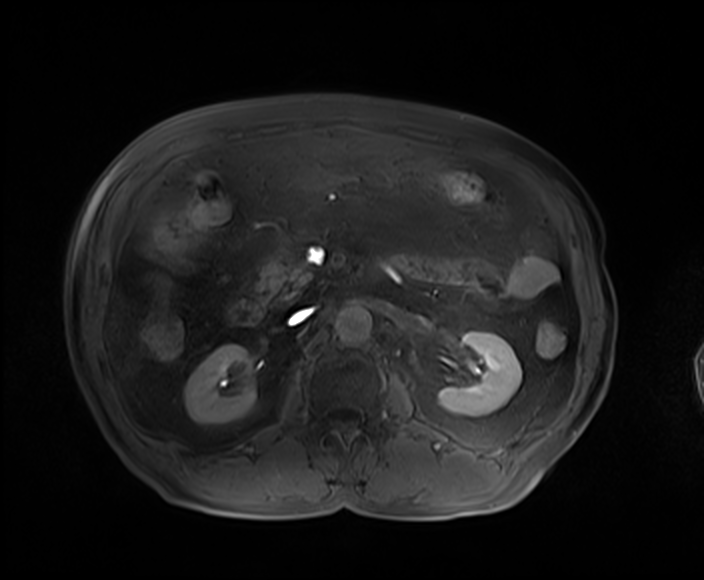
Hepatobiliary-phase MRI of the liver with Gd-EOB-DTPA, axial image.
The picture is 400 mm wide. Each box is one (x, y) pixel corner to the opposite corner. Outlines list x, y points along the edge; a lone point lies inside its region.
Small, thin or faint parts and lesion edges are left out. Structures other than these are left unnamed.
{"right paraspinal musculature": "outline 282,442 301,444 312,468 322,454 337,458 339,473 327,482 329,493 319,503 295,497 246,501 210,491 198,481 202,470 214,462 243,458 257,464", "left paraspinal musculature": "outline 398,438 425,442 440,458 467,452 495,460 501,479 481,495 451,503 374,501 368,497 368,484 356,471 356,462 362,454 375,452 383,466 386,446"}